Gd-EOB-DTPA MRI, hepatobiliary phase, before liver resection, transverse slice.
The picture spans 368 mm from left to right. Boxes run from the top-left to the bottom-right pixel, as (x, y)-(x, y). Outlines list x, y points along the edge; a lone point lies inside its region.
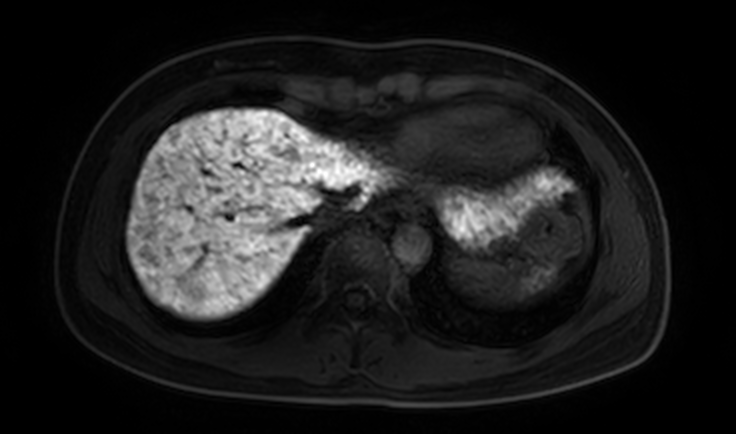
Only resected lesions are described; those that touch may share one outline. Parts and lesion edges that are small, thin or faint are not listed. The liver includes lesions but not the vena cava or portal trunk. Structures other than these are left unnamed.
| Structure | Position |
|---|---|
| liver | (126, 108)-(391, 317) and (440, 174)-(587, 261) |
| focal liver lesion | (492, 196)-(587, 261); longest diameter 52 mm here; darker than the surrounding parenchyma |